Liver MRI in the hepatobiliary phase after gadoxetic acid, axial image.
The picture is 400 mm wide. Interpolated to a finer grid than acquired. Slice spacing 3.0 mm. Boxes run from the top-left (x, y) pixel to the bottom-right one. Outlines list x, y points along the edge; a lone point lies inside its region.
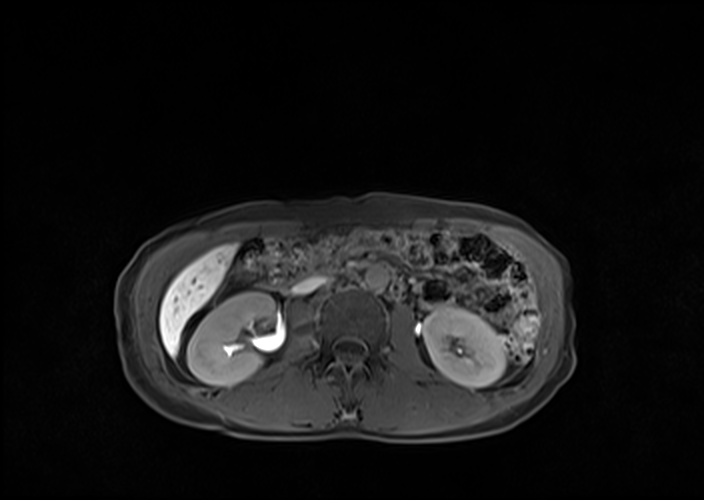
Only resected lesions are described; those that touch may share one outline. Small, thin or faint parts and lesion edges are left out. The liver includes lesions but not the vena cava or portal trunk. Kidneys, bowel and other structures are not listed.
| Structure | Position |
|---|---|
| liver | outline 220,244 237,244 237,251 217,289 185,322 179,334 179,349 172,359 160,335 164,294 192,260 |
| right paraspinal muscle group | (216, 372) to (339, 425) |
| left paraspinal muscle group | (352, 376) to (487, 431) |
No resected lesion lies on this slice.